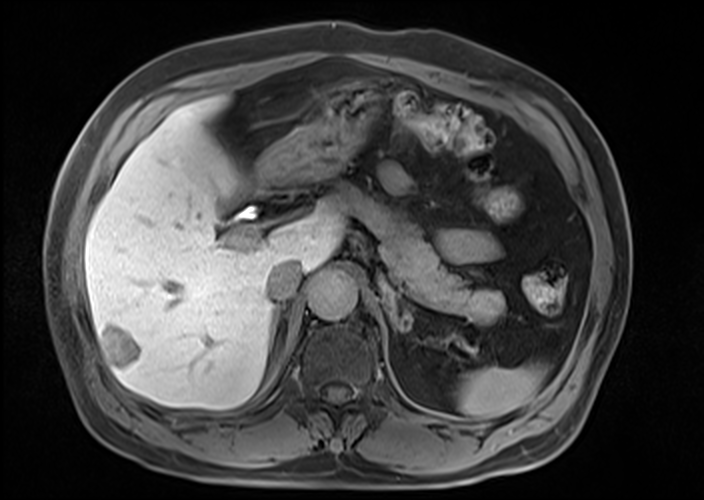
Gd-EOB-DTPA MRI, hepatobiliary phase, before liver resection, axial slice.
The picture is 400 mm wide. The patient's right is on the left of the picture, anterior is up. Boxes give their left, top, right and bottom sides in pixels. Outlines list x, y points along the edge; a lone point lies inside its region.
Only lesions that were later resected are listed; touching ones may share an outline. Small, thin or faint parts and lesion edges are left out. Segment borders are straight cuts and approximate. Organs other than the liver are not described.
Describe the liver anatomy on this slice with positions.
Segment I (caudate lobe) is seen at (310, 241). Segment IV (left medial section) lies at (190, 119). Segment V (right anterior section, inferior) lies at (154, 232). Segment VI (right posterior section, inferior) lies at (208, 349). Focal liver lesion: left=98, top=322, right=141, bottom=369, located in segment VI, 29 mm across on this slice, hypointense relative to the liver.